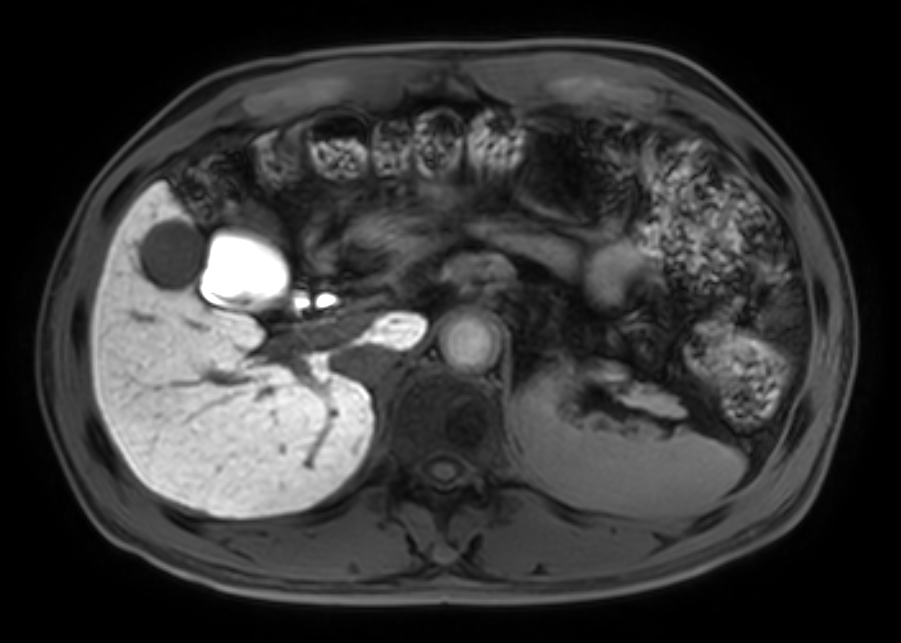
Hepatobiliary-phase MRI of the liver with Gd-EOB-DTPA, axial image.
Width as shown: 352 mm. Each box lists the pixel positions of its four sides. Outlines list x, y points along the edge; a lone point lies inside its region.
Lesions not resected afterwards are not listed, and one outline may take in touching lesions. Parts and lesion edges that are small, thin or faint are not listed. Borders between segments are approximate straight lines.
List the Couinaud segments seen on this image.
Couinaud segments I, IV, V and VI.
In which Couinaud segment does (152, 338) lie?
Couinaud segment V.